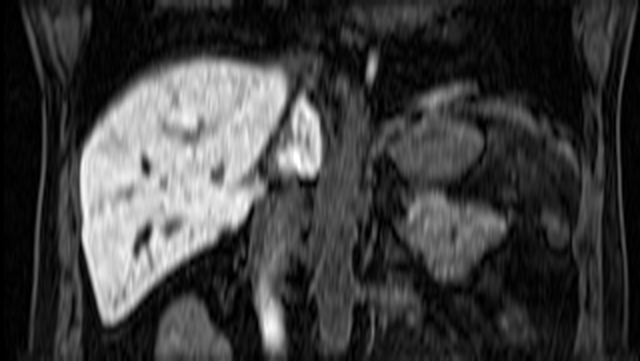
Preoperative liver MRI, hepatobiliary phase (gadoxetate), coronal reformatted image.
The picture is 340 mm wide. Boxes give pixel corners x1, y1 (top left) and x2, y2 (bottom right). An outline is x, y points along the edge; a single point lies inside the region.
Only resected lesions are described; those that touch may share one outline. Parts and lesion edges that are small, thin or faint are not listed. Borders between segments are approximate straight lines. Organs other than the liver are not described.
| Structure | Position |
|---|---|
| segment I | outline 297,96 308,96 321,119 321,167 315,179 308,179 306,174 297,174 286,157 276,156 284,142 290,139 |
| segment II | (434, 96) |
| segment V | outline 80,158 259,158 263,167 257,173 263,190 247,204 249,212 234,236 219,236 212,247 201,247 186,264 159,281 124,321 105,326 98,314 98,300 84,252 |
| segment VIII | outline 191,56 224,56 227,62 248,62 251,68 281,69 287,105 260,157 80,157 88,125 112,105 133,73 162,68 165,62 188,62 |
No lesion that was later resected is cut by this slice.